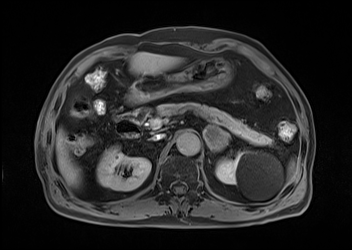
Liver MRI in the hepatobiliary phase after gadoxetic acid, transverse slice.
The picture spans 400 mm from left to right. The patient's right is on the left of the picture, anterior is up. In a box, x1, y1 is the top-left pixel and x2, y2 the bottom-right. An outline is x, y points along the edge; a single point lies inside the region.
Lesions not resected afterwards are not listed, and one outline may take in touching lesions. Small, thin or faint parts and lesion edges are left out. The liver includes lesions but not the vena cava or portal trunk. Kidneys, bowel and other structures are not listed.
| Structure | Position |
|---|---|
| liver | outline 61,129 64,145 71,160 74,164 76,164 81,176 81,183 78,187 70,188 58,170 56,159 56,135 and outline 137,52 176,56 182,57 183,59 172,68 155,74 142,74 136,72 132,67 131,58 |
| right paraspinal musculature | outline 150,202 157,204 159,207 167,207 169,203 173,203 176,206 176,212 174,214 170,211 167,214 162,215 150,215 145,218 125,219 117,217 109,210 117,205 129,203 147,204 |
| left paraspinal musculature | outline 203,203 208,205 220,204 223,206 244,208 249,211 258,211 259,213 252,217 236,219 213,219 205,216 191,216 193,209 198,208 |
This slice passes through no resected lesion.